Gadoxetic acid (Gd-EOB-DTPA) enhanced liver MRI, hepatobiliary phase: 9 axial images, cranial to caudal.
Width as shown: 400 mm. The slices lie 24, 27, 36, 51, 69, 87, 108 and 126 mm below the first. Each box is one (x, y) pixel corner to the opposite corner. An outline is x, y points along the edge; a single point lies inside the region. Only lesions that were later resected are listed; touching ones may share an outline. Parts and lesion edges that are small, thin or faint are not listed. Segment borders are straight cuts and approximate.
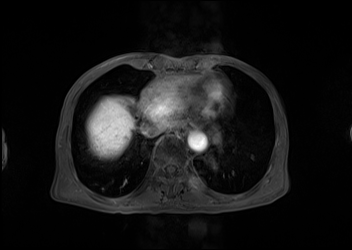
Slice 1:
Cuts segments 7 and 8.
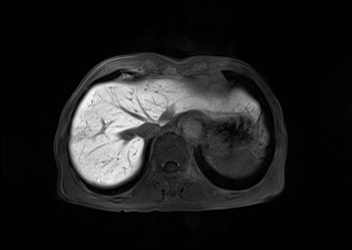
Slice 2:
Cuts segments 2, 4, 7 and 8.
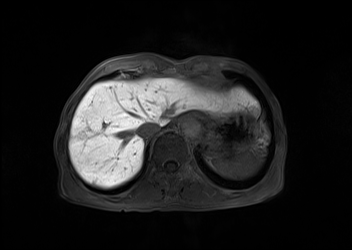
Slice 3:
Cuts segments 2, 4, 7 and 8.
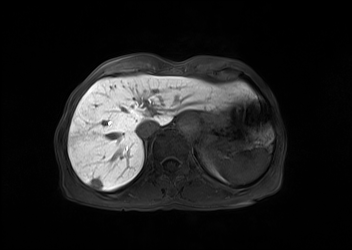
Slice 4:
Cuts segments 1, 2, 4, 7 and 8. Lesion at (90, 177) to (102, 187), in segment 7, longest diameter 16 mm here, hypointense to the surrounding liver.
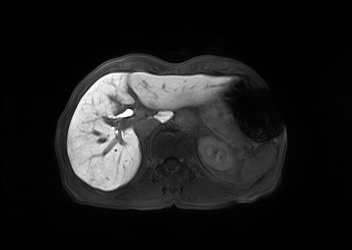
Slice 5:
Cuts segments 1, 3, 4, 5 and 6.
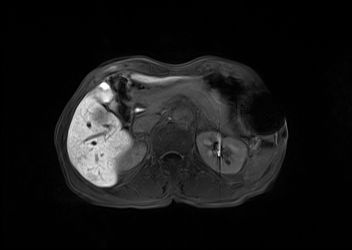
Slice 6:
Cuts segments 3, 5 and 6.
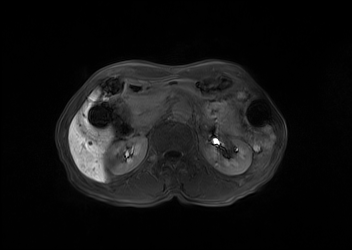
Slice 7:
Cuts segments 5 and 6.
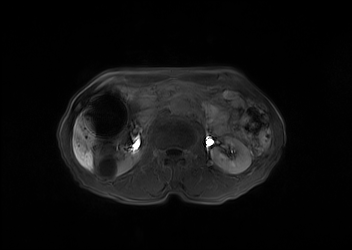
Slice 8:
Cuts the liver.
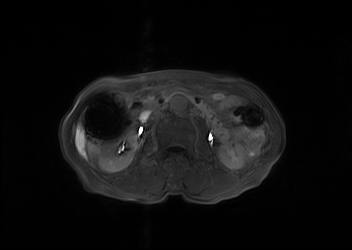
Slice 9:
Cuts the liver.
Summary: lesion in segment 7, up to 17 mm across; later resected.